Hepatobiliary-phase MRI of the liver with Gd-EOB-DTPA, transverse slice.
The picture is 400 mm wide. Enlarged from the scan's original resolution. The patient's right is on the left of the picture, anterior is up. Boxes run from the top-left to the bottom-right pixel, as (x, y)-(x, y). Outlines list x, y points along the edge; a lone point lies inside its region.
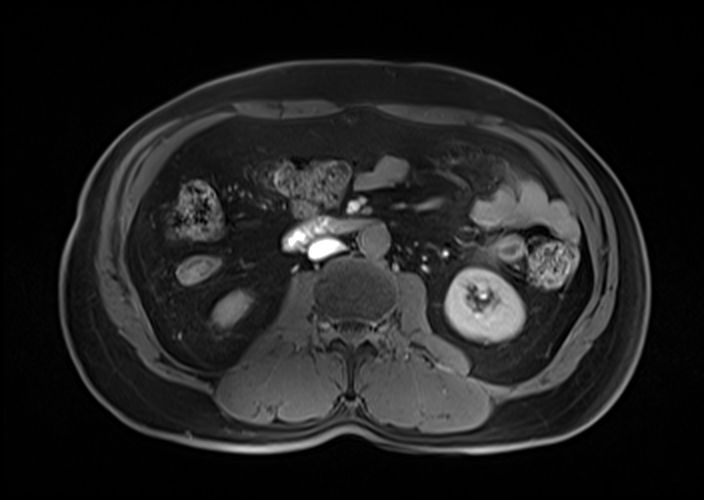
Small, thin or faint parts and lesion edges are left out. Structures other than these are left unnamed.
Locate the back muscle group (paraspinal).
The right back muscle group (paraspinal) is seen at (218, 340)-(341, 423). The left back muscle group (paraspinal) is seen at (358, 350)-(485, 431).